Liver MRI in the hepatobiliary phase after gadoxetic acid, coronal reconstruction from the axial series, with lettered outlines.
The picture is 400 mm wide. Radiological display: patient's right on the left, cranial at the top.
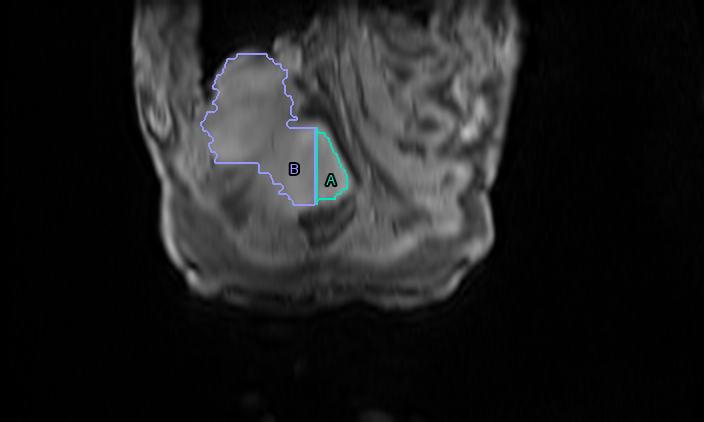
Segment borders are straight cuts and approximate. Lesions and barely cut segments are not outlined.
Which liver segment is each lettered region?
A: segment IV (left medial section)
B: segment VIII (right anterior section, superior)